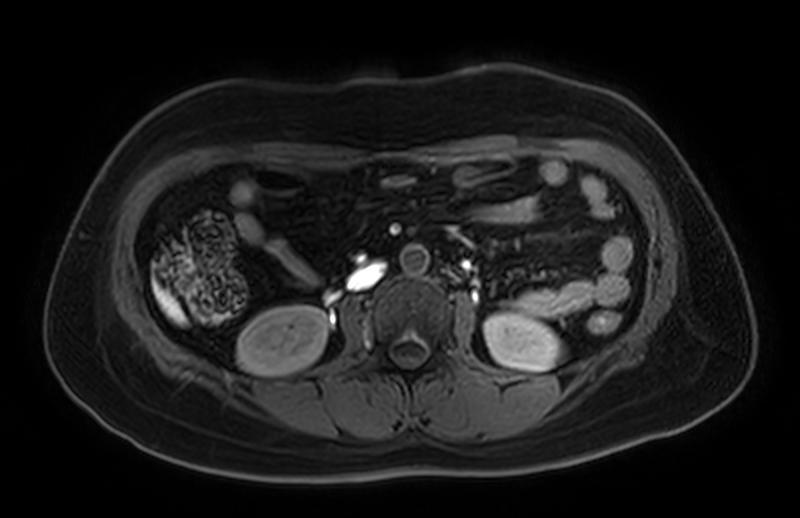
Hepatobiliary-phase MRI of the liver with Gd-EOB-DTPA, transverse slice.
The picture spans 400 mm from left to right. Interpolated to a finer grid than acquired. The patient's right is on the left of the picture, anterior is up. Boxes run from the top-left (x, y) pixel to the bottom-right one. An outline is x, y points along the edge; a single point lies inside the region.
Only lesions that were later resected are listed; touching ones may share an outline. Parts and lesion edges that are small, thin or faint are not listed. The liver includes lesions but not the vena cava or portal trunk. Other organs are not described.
The right paraspinal muscle group is seen at outline 324,378 342,384 358,380 393,382 401,400 393,431 385,437 362,437 332,421 335,435 326,437 268,413 252,393 254,380 311,384 315,399 321,400. The left paraspinal muscle group occupies outline 460,374 481,374 502,398 512,384 551,376 557,393 543,415 525,429 491,439 483,431 469,439 446,439 416,407 416,396 432,380 439,380 453,396 452,382.